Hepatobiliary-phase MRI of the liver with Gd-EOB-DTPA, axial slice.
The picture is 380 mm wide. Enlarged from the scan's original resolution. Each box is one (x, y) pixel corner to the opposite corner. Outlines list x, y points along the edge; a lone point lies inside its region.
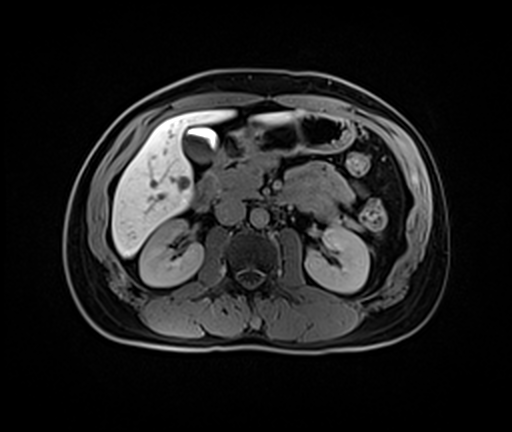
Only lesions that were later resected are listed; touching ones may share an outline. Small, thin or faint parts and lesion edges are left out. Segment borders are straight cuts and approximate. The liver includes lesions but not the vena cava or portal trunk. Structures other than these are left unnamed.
On this slice:
- Liver: outline 208,110 231,110 233,113 219,121 188,123 185,126 181,134 181,151 191,168 191,189 187,205 156,225 135,253 122,255 116,247 112,233 114,196 122,174 160,124 184,114 and outline 272,112 297,112 299,115 283,123 266,123 256,119 256,116 260,114 271,114
- Right paraspinal muscle group: outline 154,298 167,298 178,302 202,298 231,302 236,298 243,298 247,302 249,315 245,327 233,335 212,333 207,329 199,337 164,335 150,327 142,317 142,310
- Left paraspinal muscle group: outline 276,298 283,298 288,306 351,308 357,312 357,323 349,331 327,339 274,339 266,333 266,320 258,313 258,302 273,302
- Hepatic lesion: outline 178,176 187,176 189,178 189,187 187,189 178,191 178,186 176,185 176,178; located in segment V; measuring 13 mm on this slice; hypointense relative to the liver